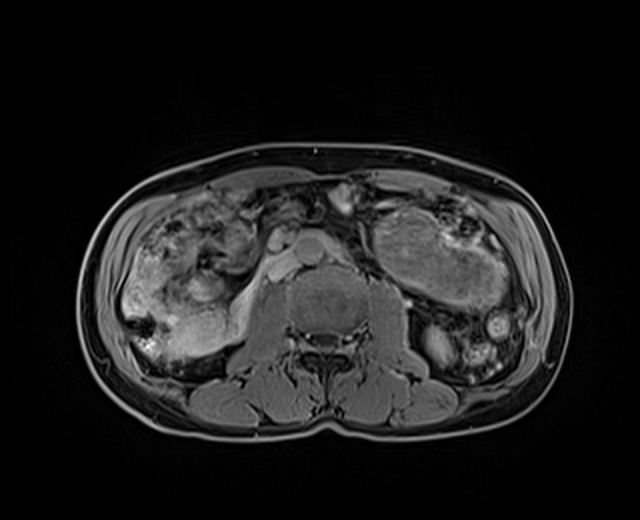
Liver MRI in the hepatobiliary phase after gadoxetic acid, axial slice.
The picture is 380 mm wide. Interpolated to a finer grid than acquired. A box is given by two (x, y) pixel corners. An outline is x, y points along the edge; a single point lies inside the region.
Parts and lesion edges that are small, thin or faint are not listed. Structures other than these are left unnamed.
{"right back muscle group (paraspinal)": "outline (278, 368) (288, 376) (298, 370) (317, 376) (321, 401) (313, 406) (307, 419) (278, 421) (260, 409) (257, 412) (259, 423) (246, 425) (214, 421) (192, 407) (192, 394) (210, 382) (243, 384) (246, 378)", "left back muscle group (paraspinal)": "outline (370, 368) (386, 374) (395, 372) (403, 376) (410, 386) (439, 382) (453, 392) (455, 409) (441, 419) (417, 425) (396, 425) (389, 419) (377, 423) (350, 419) (342, 406) (336, 403) (334, 380) (348, 372) (365, 374)"}